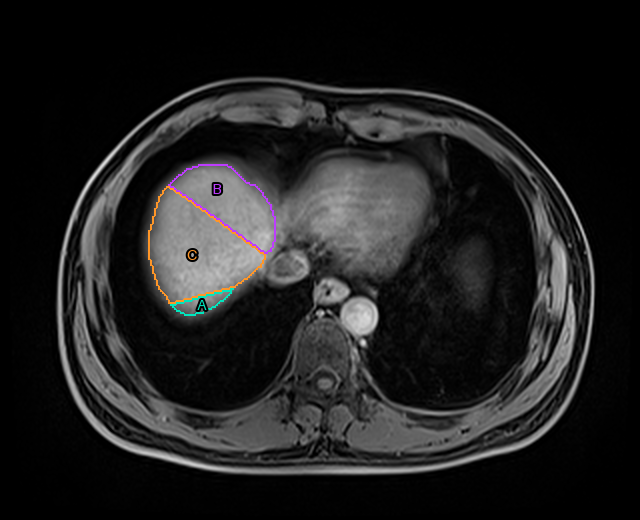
Gadoxetic acid (Gd-EOB-DTPA) enhanced liver MRI, hepatobiliary phase, axial slice, with lettered outlines.
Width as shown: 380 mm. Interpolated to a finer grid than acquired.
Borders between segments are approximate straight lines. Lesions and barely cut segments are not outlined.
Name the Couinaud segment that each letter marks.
A: segment VII (right posterior section, superior)
B: segment IV (left medial section)
C: segment VIII (right anterior section, superior)